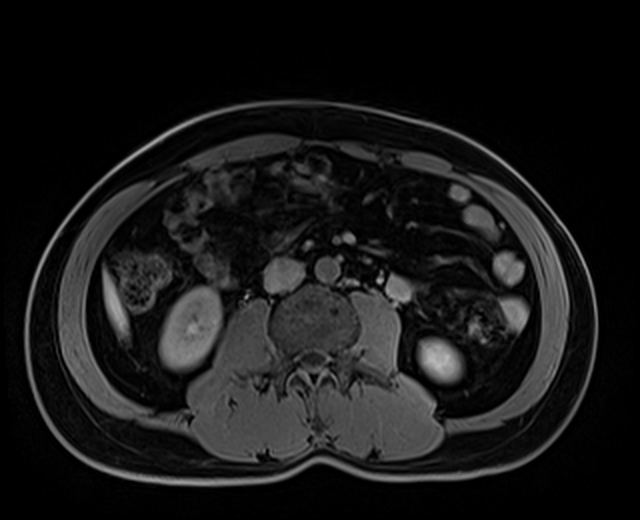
Gadoxetic acid (Gd-EOB-DTPA) enhanced liver MRI, hepatobiliary phase, axial slice.
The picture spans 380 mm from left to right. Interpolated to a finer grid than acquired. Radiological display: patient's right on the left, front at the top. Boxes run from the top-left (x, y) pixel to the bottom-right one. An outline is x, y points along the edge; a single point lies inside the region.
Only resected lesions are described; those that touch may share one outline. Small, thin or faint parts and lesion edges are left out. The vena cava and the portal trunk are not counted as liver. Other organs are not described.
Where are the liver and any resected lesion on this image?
The liver lies at outline 106,278 113,286 113,291 115,292 115,297 117,298 119,309 125,318 125,327 123,329 118,327 118,324 114,321 114,318 110,313 110,306 106,301 106,294 104,293 104,280.
This slice passes through no resected lesion.